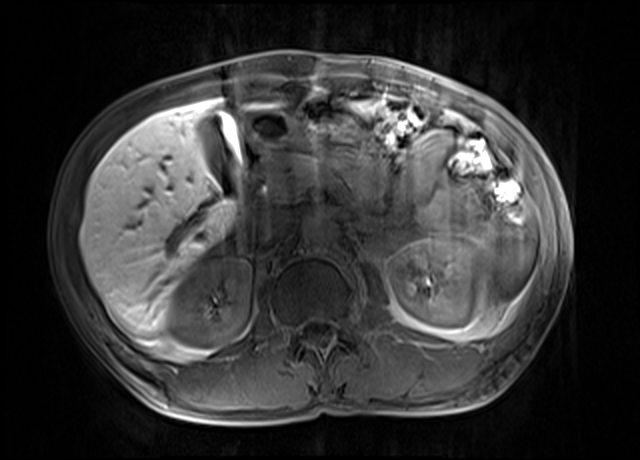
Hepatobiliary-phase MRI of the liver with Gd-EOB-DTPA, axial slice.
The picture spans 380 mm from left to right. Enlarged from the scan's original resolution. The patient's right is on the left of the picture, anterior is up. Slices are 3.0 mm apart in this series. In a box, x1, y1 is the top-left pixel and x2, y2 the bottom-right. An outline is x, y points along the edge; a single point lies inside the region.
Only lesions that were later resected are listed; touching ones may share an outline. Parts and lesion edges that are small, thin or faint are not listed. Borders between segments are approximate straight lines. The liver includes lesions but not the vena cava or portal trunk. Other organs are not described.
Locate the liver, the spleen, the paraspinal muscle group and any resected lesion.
The liver lies at outline 194,108 197,108 197,113 189,120 189,131 183,133 229,192 239,211 219,239 179,264 181,269 169,294 163,325 144,331 108,309 90,279 80,245 88,186 100,162 130,130 156,114 175,112 179,116 182,112 191,114. The spleen occupies outline 514,242 527,242 531,244 533,246 533,261 521,285 511,293 504,293 502,286 498,283 500,256. Right paraspinal muscle group: outline 270,354 284,366 307,362 317,370 317,391 307,388 309,401 305,405 212,405 201,395 188,391 180,379 184,372 195,370 202,364 233,364 245,362 252,356. The left paraspinal muscle group is seen at outline 370,338 381,338 384,342 415,340 448,350 465,350 475,356 477,363 469,375 441,389 398,393 385,401 348,401 346,390 332,383 330,370 342,358 351,358 357,370 358,352.